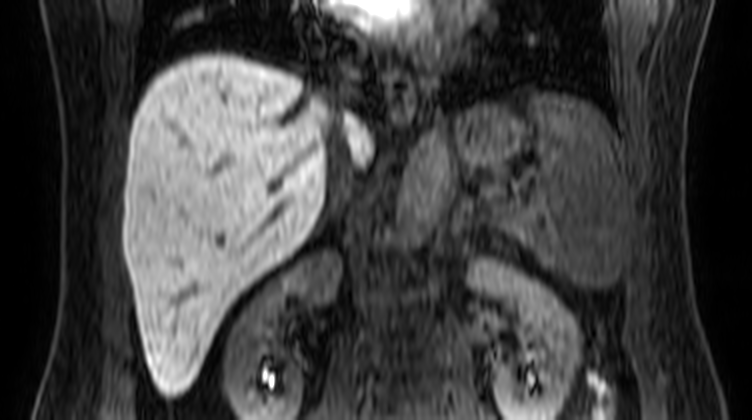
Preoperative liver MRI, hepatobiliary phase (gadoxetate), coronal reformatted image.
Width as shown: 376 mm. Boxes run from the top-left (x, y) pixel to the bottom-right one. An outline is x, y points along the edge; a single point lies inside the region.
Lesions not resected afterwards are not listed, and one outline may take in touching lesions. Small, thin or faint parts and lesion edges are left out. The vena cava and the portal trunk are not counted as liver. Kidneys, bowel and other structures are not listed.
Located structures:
- Liver: outline 195,56 238,56 251,64 284,72 299,81 305,96 321,105 325,113 321,129 323,198 305,238 253,279 225,309 189,386 176,395 165,395 146,358 134,285 124,254 124,193 130,137 146,93 163,72 and outline 347,116 354,116 369,133 373,150 366,163 357,163 348,146 344,130
- Spleen: outline 537,96 570,96 582,104 593,122 601,125 611,149 629,201 629,222 619,270 606,287 585,287 582,279 557,267 538,246 548,242 554,189 546,129 536,105 528,102
No resected lesion lies on this slice.